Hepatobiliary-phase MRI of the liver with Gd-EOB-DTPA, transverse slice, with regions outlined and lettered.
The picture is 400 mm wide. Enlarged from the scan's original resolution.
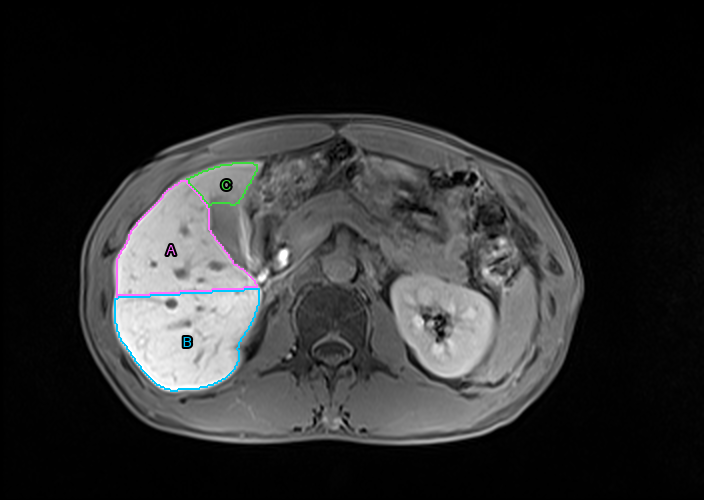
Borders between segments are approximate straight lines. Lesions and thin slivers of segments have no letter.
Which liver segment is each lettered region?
A: S5
B: S6
C: S4